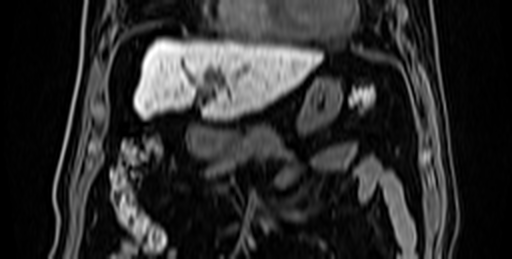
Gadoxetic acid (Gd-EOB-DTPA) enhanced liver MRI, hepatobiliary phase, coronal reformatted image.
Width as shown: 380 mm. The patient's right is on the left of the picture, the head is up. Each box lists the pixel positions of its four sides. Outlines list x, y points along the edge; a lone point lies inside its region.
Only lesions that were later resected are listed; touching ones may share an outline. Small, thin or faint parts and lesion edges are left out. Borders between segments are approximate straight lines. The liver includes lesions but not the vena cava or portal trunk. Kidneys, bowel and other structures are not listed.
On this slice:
- Liver: left=134, top=36, right=325, bottom=116
- Focal liver lesion: left=202, top=61, right=227, bottom=92; lying in segment II; measuring 24 mm on this slice; hypointense to the surrounding liver